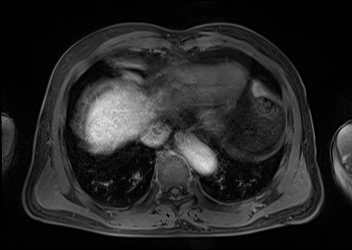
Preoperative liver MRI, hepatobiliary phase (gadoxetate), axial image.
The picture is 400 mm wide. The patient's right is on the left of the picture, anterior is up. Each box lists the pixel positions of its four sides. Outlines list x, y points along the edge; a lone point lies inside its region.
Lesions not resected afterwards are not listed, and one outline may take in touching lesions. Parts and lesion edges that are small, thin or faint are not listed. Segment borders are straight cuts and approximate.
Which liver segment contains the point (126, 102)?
Segment 4.
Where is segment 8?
Outline (91, 107) (141, 124) (139, 125) (139, 128) (135, 134) (116, 144) (114, 147) (93, 150) (86, 134) (86, 123).
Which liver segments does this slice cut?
Segments 4 and 8.